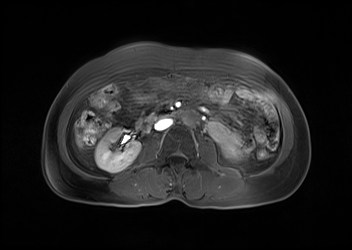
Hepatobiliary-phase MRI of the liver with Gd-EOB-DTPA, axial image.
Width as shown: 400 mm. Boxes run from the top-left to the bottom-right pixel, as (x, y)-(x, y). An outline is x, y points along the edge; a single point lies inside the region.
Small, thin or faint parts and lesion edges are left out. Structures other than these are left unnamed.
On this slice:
- Right paraspinal muscle group (erector spinae): (110, 168)-(170, 195)
- Left paraspinal muscle group (erector spinae): (204, 183)